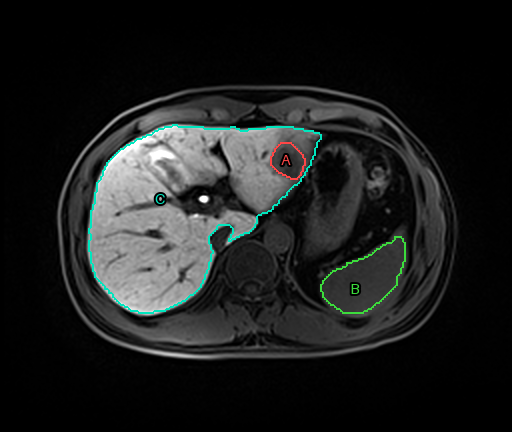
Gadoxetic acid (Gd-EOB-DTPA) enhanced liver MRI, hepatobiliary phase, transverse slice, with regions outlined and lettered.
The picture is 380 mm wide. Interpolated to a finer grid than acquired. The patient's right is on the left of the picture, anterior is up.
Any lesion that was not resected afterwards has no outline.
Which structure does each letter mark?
A: focal liver lesion (later resected)
B: spleen
C: liver